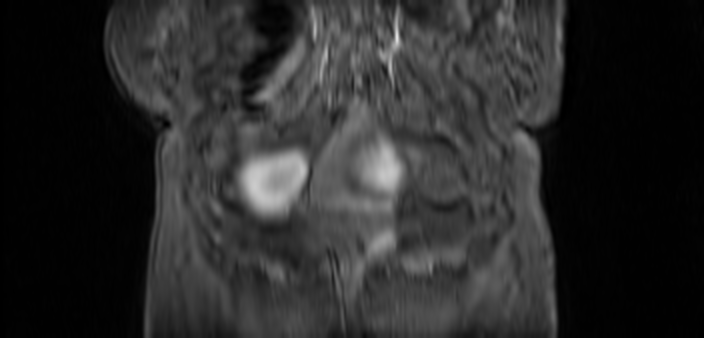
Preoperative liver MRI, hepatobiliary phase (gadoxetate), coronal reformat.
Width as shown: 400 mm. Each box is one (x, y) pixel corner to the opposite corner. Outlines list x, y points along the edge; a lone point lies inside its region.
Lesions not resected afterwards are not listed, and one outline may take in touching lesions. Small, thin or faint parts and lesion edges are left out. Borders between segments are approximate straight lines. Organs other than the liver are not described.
Segment IV: outline 275,153 292,153 294,158 301,159 301,167 307,172 295,199 285,200 271,210 248,194 246,175 263,158 273,158.
No lesion that was later resected is cut by this slice.